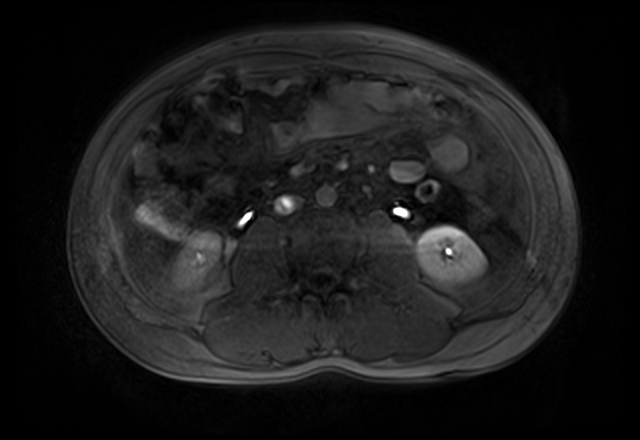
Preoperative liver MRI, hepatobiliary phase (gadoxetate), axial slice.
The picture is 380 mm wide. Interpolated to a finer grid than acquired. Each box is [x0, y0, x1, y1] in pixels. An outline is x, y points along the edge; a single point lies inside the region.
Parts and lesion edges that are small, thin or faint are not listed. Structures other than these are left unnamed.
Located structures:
- Right paraspinal muscle group: [206, 306, 315, 365]
- Left paraspinal muscle group: [340, 302, 451, 361]